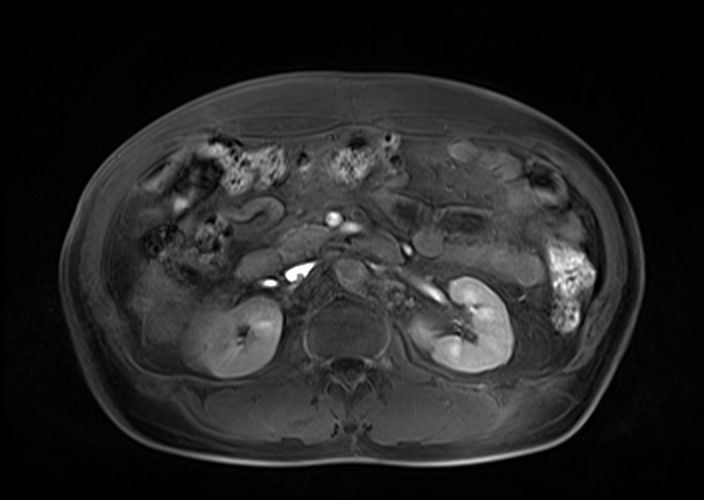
Gd-EOB-DTPA MRI, hepatobiliary phase, before liver resection, axial image.
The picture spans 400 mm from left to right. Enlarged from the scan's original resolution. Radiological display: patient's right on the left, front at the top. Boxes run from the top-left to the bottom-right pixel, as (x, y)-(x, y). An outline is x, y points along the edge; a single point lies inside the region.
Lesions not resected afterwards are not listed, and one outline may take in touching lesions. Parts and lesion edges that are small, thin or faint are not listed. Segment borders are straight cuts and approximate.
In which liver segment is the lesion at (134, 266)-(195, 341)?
Couinaud segment VI.
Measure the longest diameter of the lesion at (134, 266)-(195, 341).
About 44 mm.
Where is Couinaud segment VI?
Outline (150, 262) (161, 264) (197, 300) (183, 331) (171, 341) (152, 341) (144, 333) (142, 320) (130, 301) (130, 292) (146, 273).
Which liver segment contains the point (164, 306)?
Couinaud segment VI.
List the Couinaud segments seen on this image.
Couinaud segment VI.